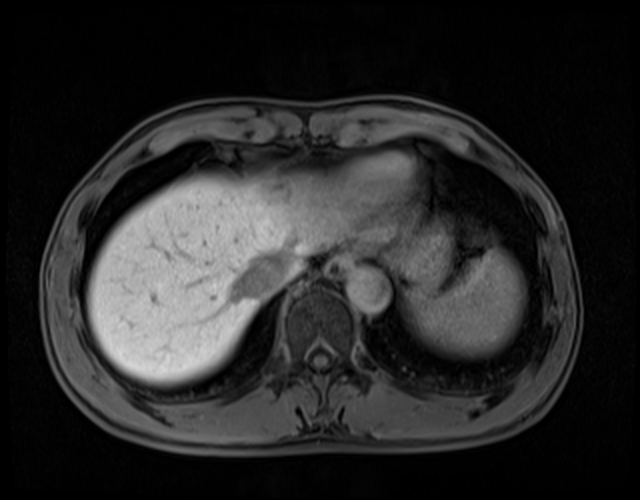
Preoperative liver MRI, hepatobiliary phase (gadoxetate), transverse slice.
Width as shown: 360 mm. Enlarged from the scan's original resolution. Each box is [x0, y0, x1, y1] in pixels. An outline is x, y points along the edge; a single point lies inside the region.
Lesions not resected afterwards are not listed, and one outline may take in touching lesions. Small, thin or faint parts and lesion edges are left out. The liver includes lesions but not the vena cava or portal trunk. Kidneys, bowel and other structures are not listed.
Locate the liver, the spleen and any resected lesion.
The liver is seen at [88, 178, 355, 385]. The spleen is seen at [420, 250, 521, 349].
This slice passes through no resected lesion.